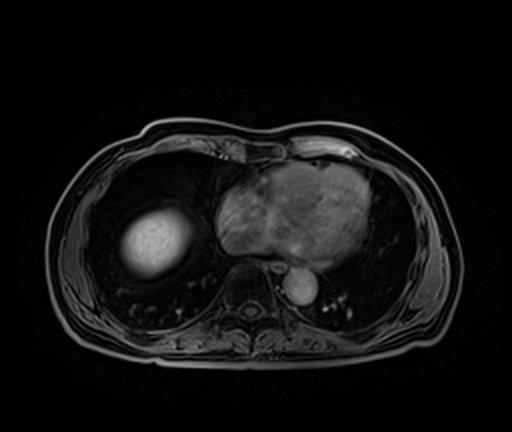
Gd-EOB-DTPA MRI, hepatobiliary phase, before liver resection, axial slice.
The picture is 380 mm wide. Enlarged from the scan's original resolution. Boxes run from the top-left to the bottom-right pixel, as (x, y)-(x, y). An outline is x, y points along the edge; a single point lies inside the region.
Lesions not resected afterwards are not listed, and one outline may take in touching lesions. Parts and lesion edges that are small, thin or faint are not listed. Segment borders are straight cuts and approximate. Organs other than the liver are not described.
{"S7": "(146, 262)", "S8": "(164, 233)"}
This slice passes through no resected lesion.